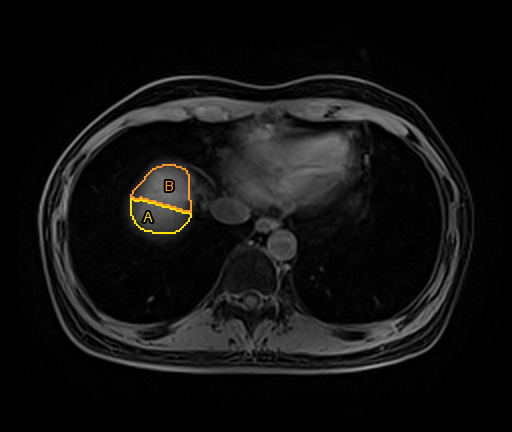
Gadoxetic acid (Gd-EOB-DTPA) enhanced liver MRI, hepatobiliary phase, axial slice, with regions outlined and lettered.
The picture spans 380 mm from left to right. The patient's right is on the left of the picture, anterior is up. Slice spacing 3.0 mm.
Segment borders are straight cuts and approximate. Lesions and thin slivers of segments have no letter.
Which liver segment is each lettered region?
A: S7
B: S8